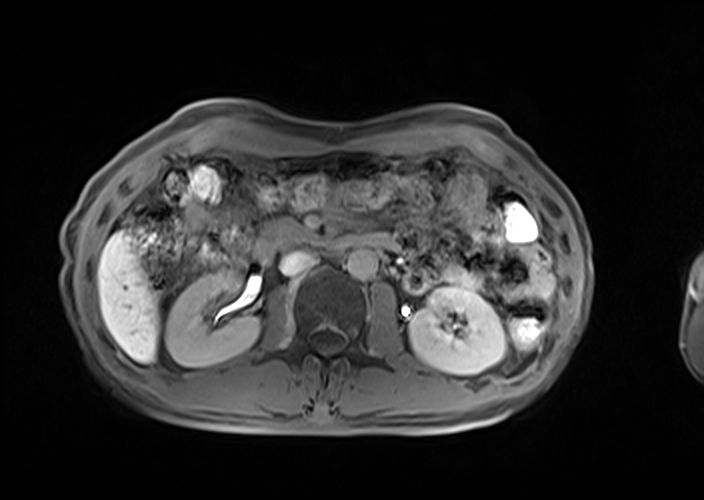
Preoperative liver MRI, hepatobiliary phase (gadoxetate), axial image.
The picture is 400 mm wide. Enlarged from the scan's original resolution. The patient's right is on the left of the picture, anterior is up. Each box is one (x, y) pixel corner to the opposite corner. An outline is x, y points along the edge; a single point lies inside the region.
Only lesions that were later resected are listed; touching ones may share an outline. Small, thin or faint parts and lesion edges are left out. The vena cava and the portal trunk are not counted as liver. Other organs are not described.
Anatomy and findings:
- Liver: (98, 228) to (159, 363)
- Right paraspinal muscle group (erector spinae): (275, 389)
- Left paraspinal muscle group (erector spinae): (330, 368) to (467, 415)
This slice passes through no resected lesion.